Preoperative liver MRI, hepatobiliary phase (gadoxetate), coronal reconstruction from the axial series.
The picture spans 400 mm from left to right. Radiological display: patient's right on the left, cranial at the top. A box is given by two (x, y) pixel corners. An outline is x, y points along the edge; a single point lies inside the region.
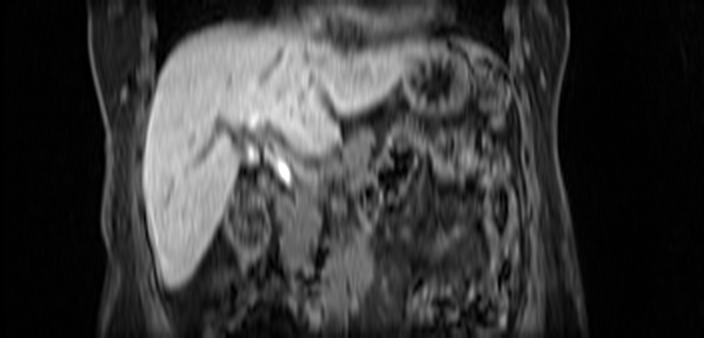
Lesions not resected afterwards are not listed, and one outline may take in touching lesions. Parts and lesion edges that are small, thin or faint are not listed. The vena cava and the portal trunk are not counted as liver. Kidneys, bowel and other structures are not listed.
{"liver": "outline (205, 26) (294, 32) (309, 43) (307, 53) (411, 61) (384, 99) (356, 115) (337, 115) (332, 96) (321, 96) (331, 125) (341, 133) (341, 141) (328, 152) (308, 157) (289, 147) (274, 126) (231, 131) (231, 151) (239, 154) (237, 172) (217, 230) (185, 289) (166, 289) (148, 230) (144, 143) (158, 75) (174, 48)"}
This slice passes through no resected lesion.